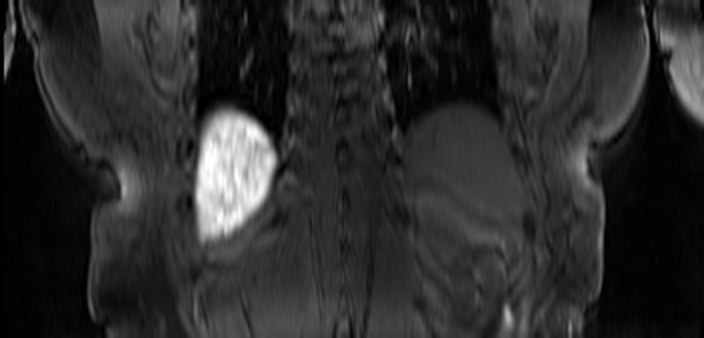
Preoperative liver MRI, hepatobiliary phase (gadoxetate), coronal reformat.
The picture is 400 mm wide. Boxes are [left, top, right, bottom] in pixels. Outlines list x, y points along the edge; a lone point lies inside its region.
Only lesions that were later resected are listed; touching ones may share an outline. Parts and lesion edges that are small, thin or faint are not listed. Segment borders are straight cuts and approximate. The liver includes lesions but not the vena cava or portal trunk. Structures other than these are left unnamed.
{"liver": "[194, 106, 277, 242]", "spleen": "[416, 111, 521, 221]"}
No lesion that was later resected is cut by this slice.